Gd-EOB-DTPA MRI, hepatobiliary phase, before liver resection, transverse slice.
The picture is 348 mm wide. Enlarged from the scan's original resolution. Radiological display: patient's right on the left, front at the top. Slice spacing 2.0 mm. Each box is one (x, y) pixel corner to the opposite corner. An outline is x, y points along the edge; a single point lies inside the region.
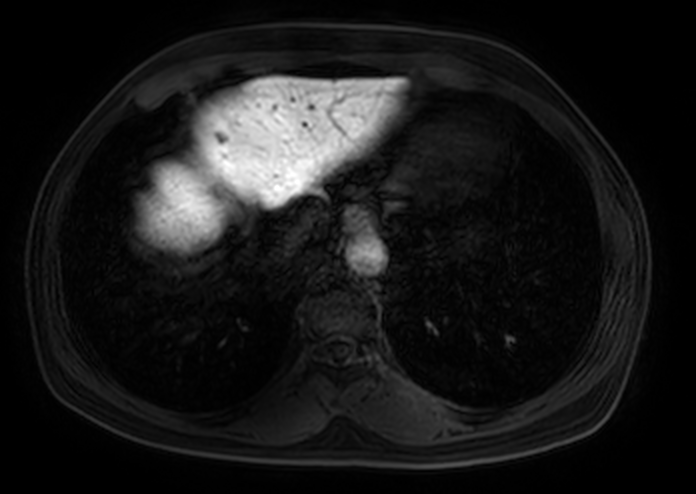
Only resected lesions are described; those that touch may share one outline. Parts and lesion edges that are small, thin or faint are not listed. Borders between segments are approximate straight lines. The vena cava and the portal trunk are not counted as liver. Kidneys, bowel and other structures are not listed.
Liver: outline 268,76 315,76 328,80 397,78 409,82 409,87 399,100 385,135 372,141 361,155 332,165 293,195 278,199 271,209 246,199 239,217 224,227 219,239 203,251 170,255 154,249 134,215 136,198 150,172 166,160 194,151 192,122 206,98.